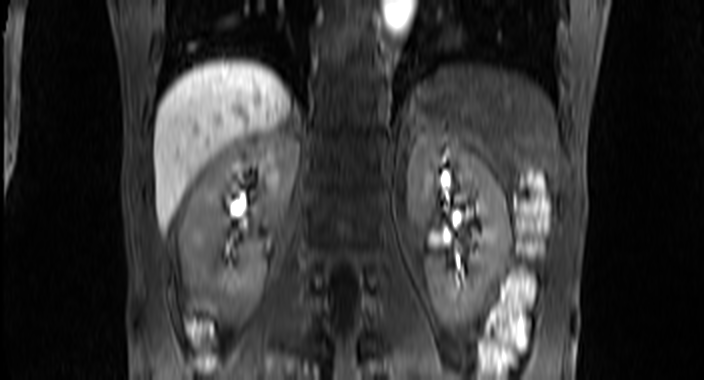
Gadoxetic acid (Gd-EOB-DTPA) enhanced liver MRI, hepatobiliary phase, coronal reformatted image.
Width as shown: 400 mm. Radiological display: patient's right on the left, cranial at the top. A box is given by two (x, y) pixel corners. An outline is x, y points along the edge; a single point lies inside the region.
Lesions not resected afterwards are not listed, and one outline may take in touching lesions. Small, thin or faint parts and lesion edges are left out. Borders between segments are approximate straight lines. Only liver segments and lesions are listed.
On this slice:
- S6: outline (153, 147) (221, 148) (208, 163) (201, 164) (197, 178) (193, 178) (183, 191) (167, 223) (167, 236) (160, 236) (162, 228) (156, 220)
- S7: (152, 58)-(287, 147)